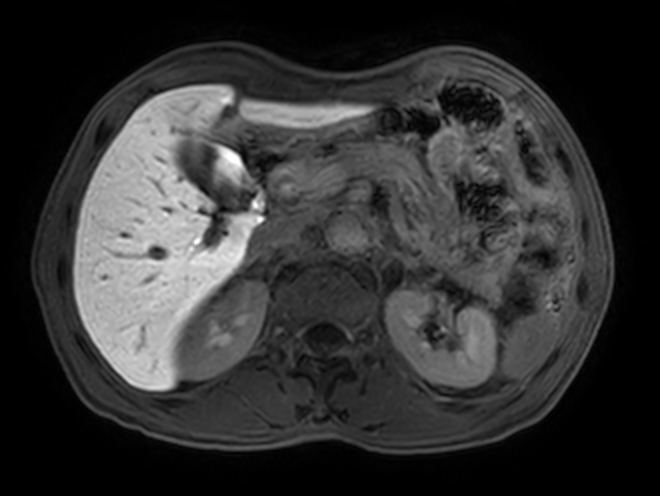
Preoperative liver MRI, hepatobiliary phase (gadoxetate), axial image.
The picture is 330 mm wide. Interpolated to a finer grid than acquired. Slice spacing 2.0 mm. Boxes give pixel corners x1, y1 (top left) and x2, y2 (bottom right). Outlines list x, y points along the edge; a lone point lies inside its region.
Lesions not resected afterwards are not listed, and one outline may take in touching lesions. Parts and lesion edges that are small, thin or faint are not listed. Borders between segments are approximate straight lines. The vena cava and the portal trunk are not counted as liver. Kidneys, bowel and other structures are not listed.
The liver lies at x1=74 y1=84 x2=255 y2=389 and x1=240 y1=100 x2=365 y2=127. The spleen lies at x1=500 y1=318 x2=549 y2=377. Right paraspinal muscle group (erector spinae): (254, 401). Left paraspinal muscle group (erector spinae): (399, 406).